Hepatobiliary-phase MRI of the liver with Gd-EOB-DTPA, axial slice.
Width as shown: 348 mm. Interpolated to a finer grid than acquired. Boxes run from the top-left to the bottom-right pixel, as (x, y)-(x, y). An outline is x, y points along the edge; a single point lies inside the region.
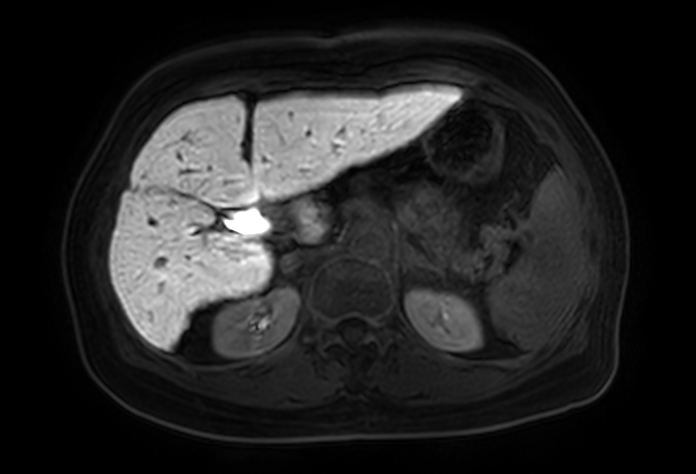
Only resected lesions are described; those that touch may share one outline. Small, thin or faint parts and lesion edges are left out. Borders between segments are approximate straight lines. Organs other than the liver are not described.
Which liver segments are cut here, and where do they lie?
Segment III is seen at (299, 141). Segment IV is seen at (208, 135). Segment V is seen at (163, 188). Segment VI: (157, 296).
No lesion that was later resected is cut by this slice.